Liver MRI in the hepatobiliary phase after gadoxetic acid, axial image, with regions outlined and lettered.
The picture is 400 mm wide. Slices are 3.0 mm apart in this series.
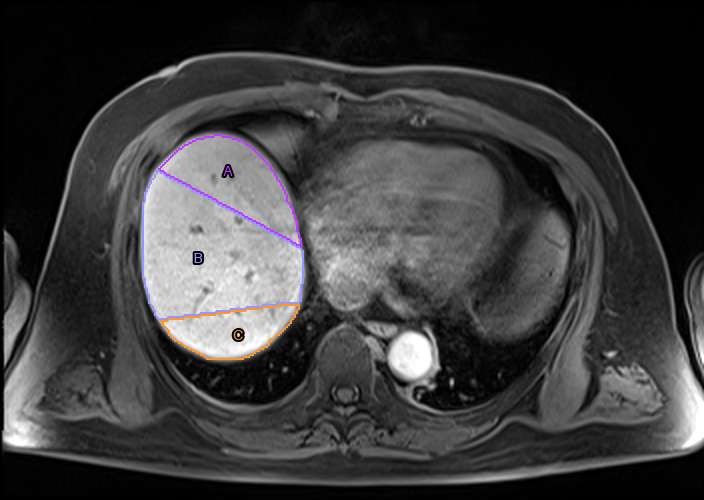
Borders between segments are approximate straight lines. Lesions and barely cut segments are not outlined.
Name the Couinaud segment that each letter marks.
A: segment IV (left medial section)
B: segment VIII (right anterior section, superior)
C: segment VII (right posterior section, superior)